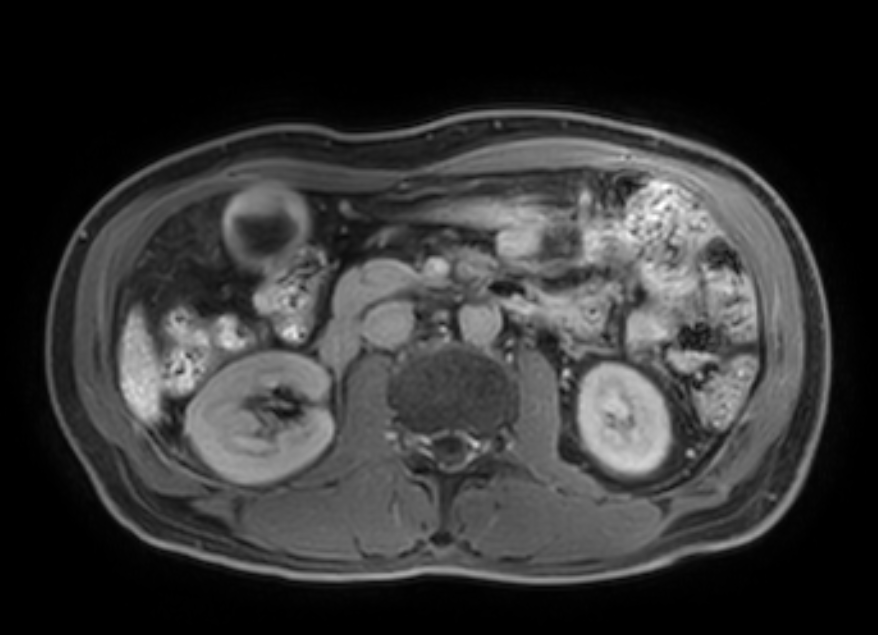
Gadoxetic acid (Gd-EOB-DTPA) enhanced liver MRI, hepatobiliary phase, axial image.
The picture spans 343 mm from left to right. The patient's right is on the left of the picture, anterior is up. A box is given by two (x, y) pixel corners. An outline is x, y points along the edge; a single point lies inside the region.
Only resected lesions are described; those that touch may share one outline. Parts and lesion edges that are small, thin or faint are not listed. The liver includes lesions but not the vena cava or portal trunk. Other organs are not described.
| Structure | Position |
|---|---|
| liver | (122, 305)-(156, 418) |
| right paraspinal muscle group (erector spinae) | (244, 460)-(432, 554) |
| left paraspinal muscle group (erector spinae) | (457, 473)-(660, 559) |